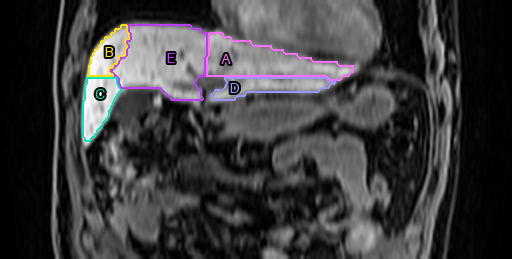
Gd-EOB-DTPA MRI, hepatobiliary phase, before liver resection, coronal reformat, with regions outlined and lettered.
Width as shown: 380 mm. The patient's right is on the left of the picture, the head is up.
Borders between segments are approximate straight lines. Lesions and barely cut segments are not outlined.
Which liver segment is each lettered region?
A: Couinaud segment II
B: Couinaud segment VIII
C: Couinaud segment V
D: Couinaud segment III
E: Couinaud segment IV